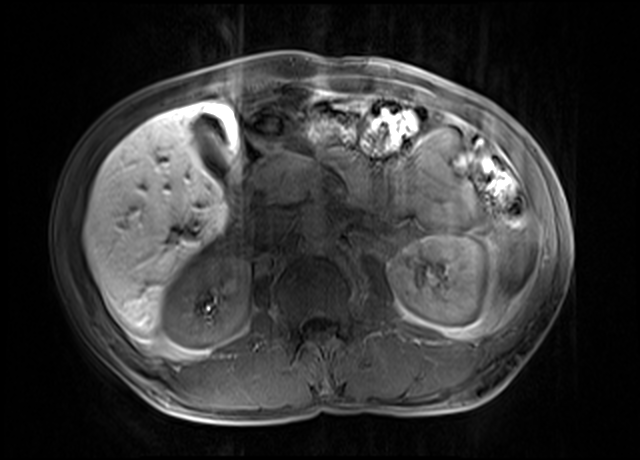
Hepatobiliary-phase MRI of the liver with Gd-EOB-DTPA, axial slice.
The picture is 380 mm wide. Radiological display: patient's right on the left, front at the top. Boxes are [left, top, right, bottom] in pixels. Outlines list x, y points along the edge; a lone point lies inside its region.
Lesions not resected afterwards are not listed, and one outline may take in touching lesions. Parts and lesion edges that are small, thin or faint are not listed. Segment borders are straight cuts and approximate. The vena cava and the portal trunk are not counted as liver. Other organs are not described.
{"liver": "[86, 104, 229, 331]", "spleen": "[508, 248, 527, 281]", "right paraspinal muscle group (erector spinae)": "[174, 348, 323, 407]", "left paraspinal muscle group (erector spinae)": "[332, 338, 475, 399]"}
No resected lesion lies on this slice.